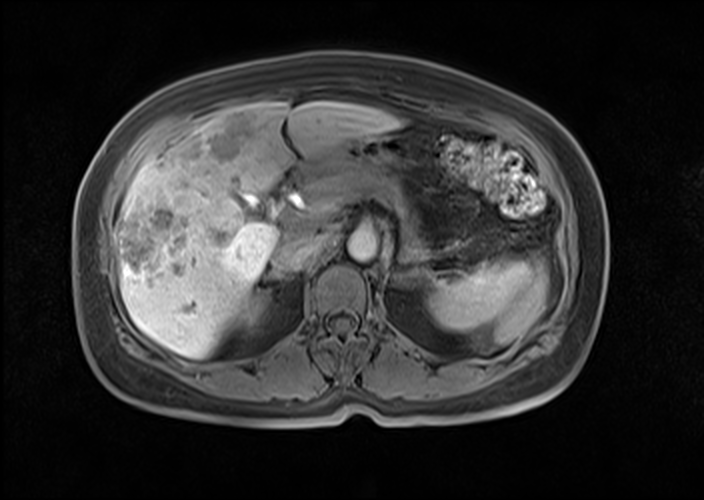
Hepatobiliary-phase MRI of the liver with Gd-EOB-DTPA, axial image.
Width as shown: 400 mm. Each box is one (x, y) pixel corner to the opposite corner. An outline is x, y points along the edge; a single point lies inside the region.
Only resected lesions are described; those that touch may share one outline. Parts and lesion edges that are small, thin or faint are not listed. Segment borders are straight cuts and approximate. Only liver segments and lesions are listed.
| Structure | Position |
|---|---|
| segment III | outline 316,100 363,102 397,112 409,120 409,125 312,159 294,147 288,133 288,116 294,106 |
| segment IV | outline 268,100 287,100 291,104 291,111 281,124 281,137 295,154 295,163 277,185 252,197 240,191 224,169 218,150 200,128 204,122 224,112 |
| segment V | outline 198,130 217,150 223,169 243,194 239,198 241,223 279,228 279,245 263,264 257,279 120,289 114,228 126,190 148,162 |
| segment VI | outline 240,280 257,281 241,304 227,337 211,355 201,359 180,355 142,331 132,321 122,295 122,290 |
| focal liver lesion | outline 238,110 263,137 249,155 200,171 183,188 197,204 193,237 167,258 150,289 145,269 134,275 126,267 120,224 140,202 172,195 180,174 158,167 160,156 196,132 215,136; located in segment V with extension into segment IV; longest diameter 114 mm here |